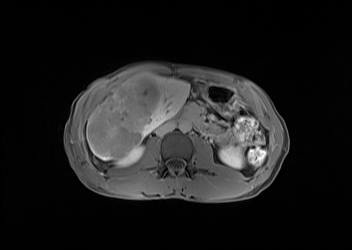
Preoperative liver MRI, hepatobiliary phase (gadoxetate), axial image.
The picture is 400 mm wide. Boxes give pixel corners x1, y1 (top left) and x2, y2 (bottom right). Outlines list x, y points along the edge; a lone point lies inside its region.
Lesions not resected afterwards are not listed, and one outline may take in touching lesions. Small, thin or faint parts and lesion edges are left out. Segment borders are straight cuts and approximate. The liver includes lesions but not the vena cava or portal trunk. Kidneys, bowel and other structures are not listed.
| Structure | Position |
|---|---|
| liver | x1=87 y1=71 x2=189 y2=160 |
| right paraspinal musculature | (142, 182) |
| left paraspinal musculature | x1=181 y1=175 x2=246 y2=197 |
| liver lesion | x1=88 y1=76 x2=161 y2=158; located in segments IV, V and VI; 107 mm across on this slice |